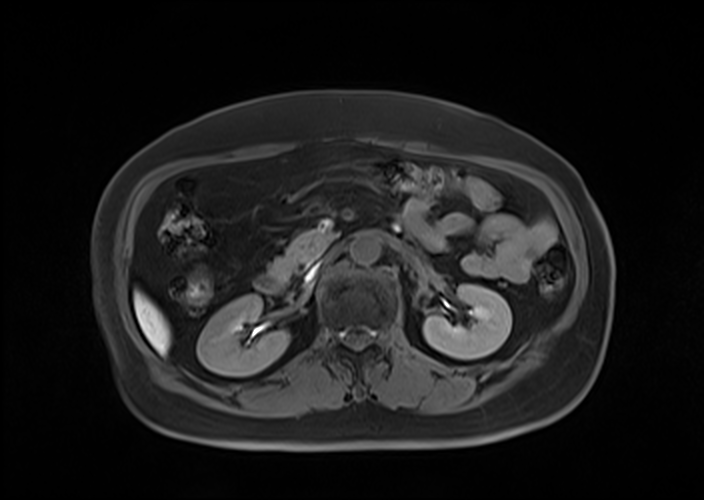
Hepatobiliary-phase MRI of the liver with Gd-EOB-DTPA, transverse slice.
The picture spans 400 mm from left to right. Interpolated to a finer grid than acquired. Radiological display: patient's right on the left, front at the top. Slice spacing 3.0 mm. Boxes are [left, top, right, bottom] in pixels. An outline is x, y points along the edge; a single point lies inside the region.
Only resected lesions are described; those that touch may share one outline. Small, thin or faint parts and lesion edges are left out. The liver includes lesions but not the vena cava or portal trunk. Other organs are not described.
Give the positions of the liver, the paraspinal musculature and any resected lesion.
The liver is seen at outline 136,294 143,296 157,310 167,328 169,339 167,340 167,349 163,353 160,353 150,343 140,325 140,320 136,315 136,306 134,305. The right paraspinal musculature is seen at [240, 364, 351, 415]. Left paraspinal musculature: [366, 362, 475, 413].
This slice passes through no resected lesion.